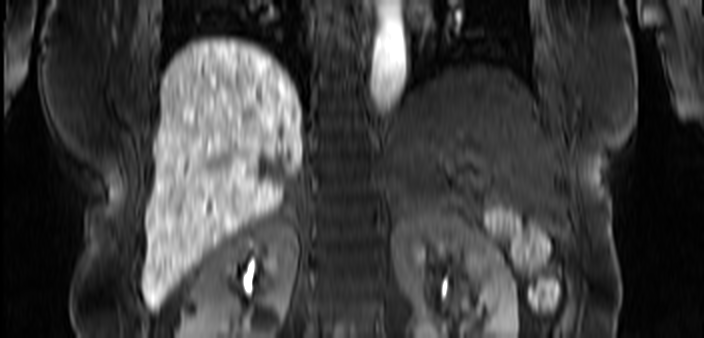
Hepatobiliary-phase MRI of the liver with Gd-EOB-DTPA, coronal reconstruction from the axial series.
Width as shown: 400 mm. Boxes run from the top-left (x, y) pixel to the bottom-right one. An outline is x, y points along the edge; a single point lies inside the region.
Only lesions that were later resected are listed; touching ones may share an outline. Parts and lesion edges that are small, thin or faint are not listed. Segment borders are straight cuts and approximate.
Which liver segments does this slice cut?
S6, S7 and S8.
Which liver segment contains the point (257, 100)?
S7.
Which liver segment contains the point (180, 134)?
S8.